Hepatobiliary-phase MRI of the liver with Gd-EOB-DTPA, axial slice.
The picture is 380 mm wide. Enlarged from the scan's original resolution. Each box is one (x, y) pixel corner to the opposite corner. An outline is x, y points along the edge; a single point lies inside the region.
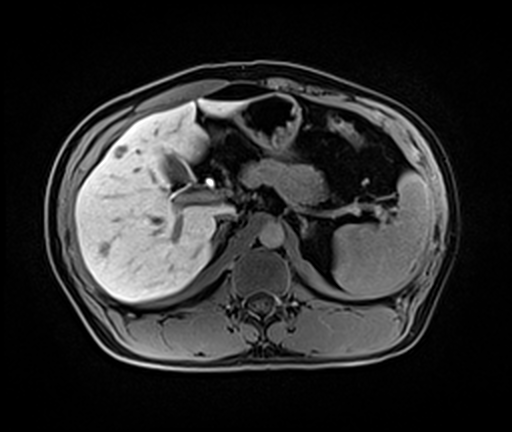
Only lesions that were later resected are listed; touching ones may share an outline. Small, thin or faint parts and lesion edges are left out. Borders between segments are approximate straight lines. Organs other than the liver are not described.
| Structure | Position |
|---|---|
| segment III | outline 200,100 233,100 234,102 243,102 243,105 230,111 227,115 214,115 200,107 198,103 |
| segment IV | outline 190,102 195,104 195,125 201,130 201,143 197,155 186,159 177,153 168,153 162,157 128,133 138,120 |
| segment V | outline 126,132 163,158 163,175 169,184 171,205 176,210 183,210 188,206 211,206 215,208 215,215 121,223 78,223 76,200 84,182 104,159 108,150 |
| segment VI | outline 176,218 213,218 215,224 213,233 209,236 207,263 181,289 159,297 124,301 108,293 96,281 80,249 78,224 121,224 |
| liver lesion 1 | outline 102,242 107,242 109,244 109,253 107,255 102,255 100,253 100,244; lying in segment VI; 11 mm across on this slice; hypointense relative to the liver |
| liver lesion 2 | outline 120,144 125,144 127,146 127,151 121,157 116,157 114,155 114,148; located in segment V; longest diameter 12 mm here; hypointense to the surrounding liver |